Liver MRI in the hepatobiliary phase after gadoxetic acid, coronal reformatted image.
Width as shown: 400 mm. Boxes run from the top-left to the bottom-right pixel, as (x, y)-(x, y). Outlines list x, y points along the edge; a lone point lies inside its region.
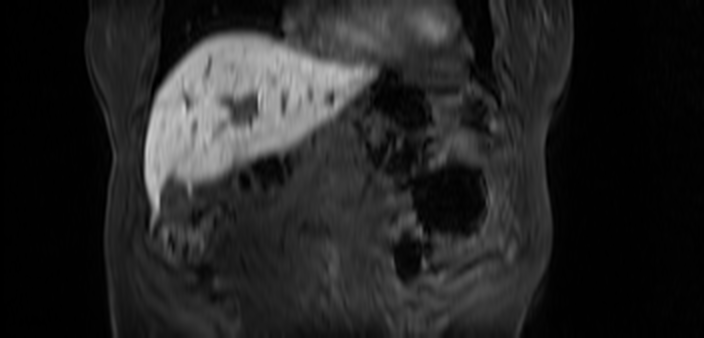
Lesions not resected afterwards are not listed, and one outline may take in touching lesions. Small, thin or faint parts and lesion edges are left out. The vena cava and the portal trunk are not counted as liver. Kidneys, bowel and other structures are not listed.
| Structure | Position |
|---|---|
| liver | outline (237, 32) (268, 37) (279, 48) (317, 63) (368, 69) (369, 77) (331, 120) (299, 136) (292, 147) (255, 152) (246, 163) (231, 163) (226, 173) (199, 173) (197, 178) (169, 168) (157, 196) (161, 215) (154, 220) (144, 178) (144, 143) (158, 91) (194, 48) |
No lesion that was later resected is cut by this slice.